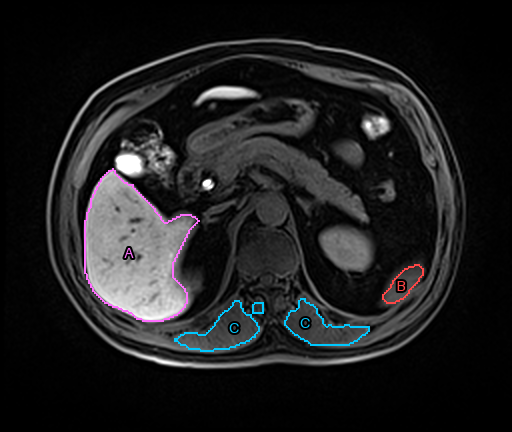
Hepatobiliary-phase MRI of the liver with Gd-EOB-DTPA, transverse slice, with lettered outlines.
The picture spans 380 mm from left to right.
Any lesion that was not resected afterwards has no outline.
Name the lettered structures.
A: liver
B: spleen
C: paraspinal muscle group (erector spinae)